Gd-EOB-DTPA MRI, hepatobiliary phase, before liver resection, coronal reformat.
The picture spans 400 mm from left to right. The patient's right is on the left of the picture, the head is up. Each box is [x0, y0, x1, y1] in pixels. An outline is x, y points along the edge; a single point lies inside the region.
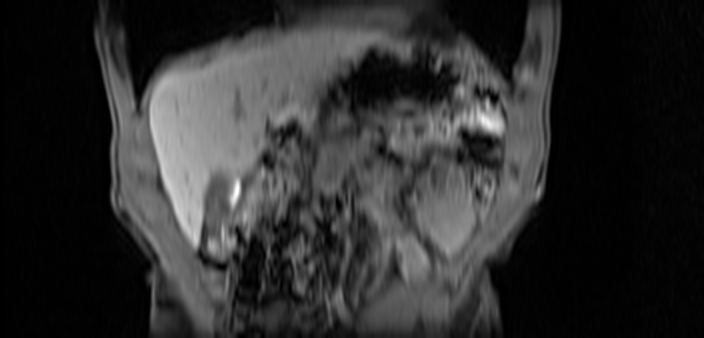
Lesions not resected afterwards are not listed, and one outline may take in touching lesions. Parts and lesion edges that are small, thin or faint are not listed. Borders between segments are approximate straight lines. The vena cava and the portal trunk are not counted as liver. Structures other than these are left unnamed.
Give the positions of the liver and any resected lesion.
Liver: outline 313,26 360,26 363,32 384,32 387,40 343,62 278,126 267,120 263,146 250,168 209,175 193,242 180,225 154,146 154,85 175,63 206,63 227,42 264,42 285,32 310,32.
This slice passes through no resected lesion.